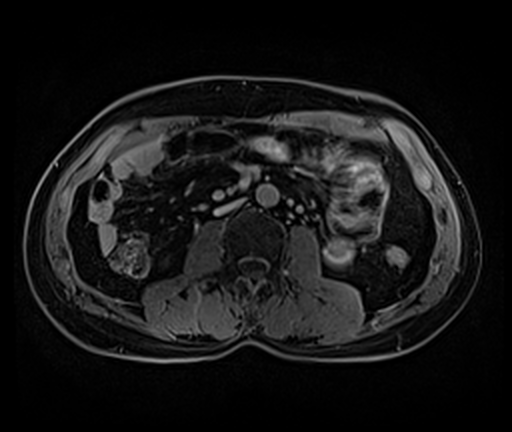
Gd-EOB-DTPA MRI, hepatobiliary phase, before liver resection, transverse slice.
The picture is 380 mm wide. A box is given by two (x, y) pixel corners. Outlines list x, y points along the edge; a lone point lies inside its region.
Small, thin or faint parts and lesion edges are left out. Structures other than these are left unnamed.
The right back muscle group (paraspinal) is seen at (146, 290)-(241, 339). The left back muscle group (paraspinal) is seen at (258, 296)-(359, 339).